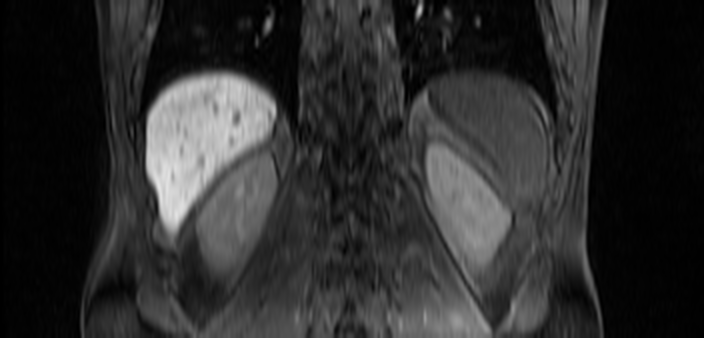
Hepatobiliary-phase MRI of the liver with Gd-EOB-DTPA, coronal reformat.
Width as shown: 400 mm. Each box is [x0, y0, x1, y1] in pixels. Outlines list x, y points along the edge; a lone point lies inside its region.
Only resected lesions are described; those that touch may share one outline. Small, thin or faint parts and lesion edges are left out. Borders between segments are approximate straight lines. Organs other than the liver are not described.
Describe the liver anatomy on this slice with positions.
S6 lies at outline 146,137 262,137 263,141 250,142 248,147 235,152 228,163 223,163 215,178 203,186 197,199 183,212 179,230 165,231 160,220 160,196 148,178. S7 lies at outline 199,74 234,74 237,79 248,79 251,85 268,90 275,101 275,120 269,122 267,135 146,136 148,112 154,109 156,101 172,85 180,85 183,79 196,79.